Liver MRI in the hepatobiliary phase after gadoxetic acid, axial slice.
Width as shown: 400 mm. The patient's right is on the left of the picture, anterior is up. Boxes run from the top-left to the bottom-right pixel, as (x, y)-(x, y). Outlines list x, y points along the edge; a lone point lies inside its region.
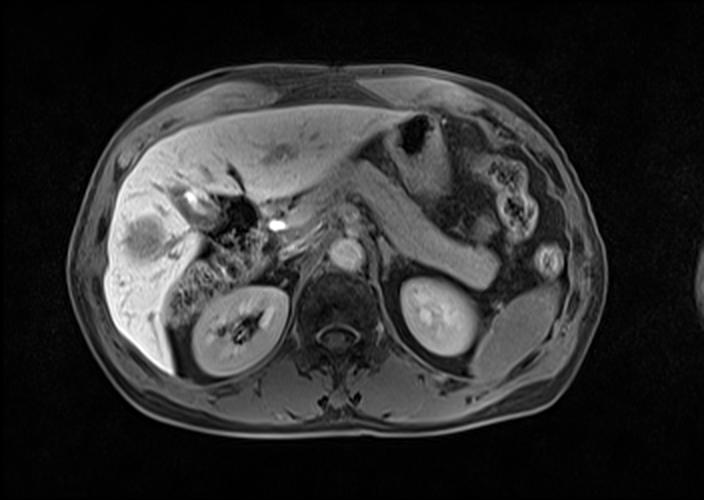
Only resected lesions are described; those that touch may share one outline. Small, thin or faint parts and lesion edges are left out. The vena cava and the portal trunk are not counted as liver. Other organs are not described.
The liver occupies outline (306, 104) (359, 104) (413, 113) (362, 139) (323, 179) (281, 199) (256, 201) (246, 195) (239, 173) (235, 176) (239, 193) (233, 195) (210, 195) (195, 185) (167, 188) (179, 213) (201, 232) (203, 243) (165, 300) (163, 329) (175, 377) (164, 373) (116, 329) (104, 297) (106, 236) (122, 180) (152, 146) (170, 134) (221, 120) (222, 116). The spleen occupies (474, 292)-(553, 377). Right back muscle group (paraspinal): (214, 362)-(329, 419). The left back muscle group (paraspinal) is seen at (346, 360)-(463, 417). The liver lesion is seen at (126, 216)-(161, 259), 26 mm across on this slice, hypointense relative to the liver.